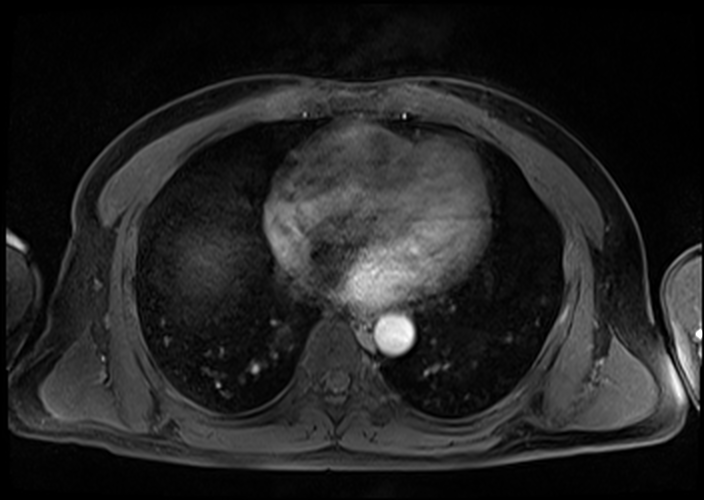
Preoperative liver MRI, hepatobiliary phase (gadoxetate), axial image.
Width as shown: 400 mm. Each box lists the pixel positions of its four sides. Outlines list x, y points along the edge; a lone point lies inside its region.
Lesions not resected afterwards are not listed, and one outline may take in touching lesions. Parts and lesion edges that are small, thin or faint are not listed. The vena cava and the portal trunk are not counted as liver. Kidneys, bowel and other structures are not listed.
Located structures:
- Liver: (205, 260)
No lesion that was later resected is cut by this slice.